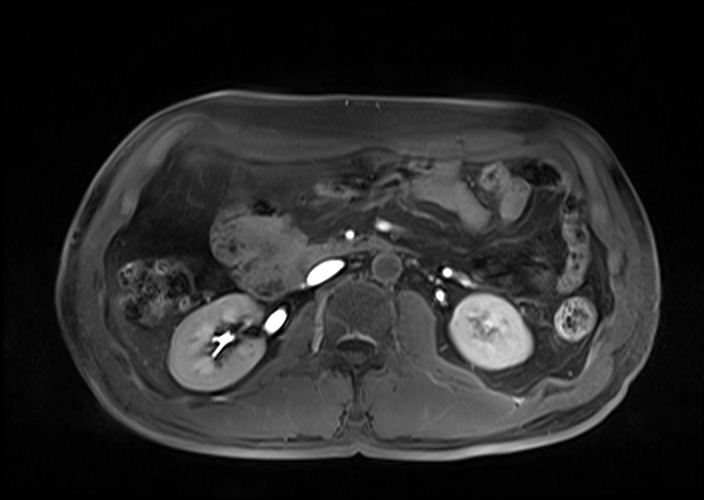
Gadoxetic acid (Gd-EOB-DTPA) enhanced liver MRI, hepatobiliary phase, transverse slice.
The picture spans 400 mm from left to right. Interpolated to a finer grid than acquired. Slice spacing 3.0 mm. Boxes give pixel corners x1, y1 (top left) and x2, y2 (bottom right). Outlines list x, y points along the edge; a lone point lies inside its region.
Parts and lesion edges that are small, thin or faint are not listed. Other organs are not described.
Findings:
- Right back muscle group (paraspinal): x1=194 y1=376 x2=349 y2=437
- Left back muscle group (paraspinal): x1=364 y1=366 x2=515 y2=437